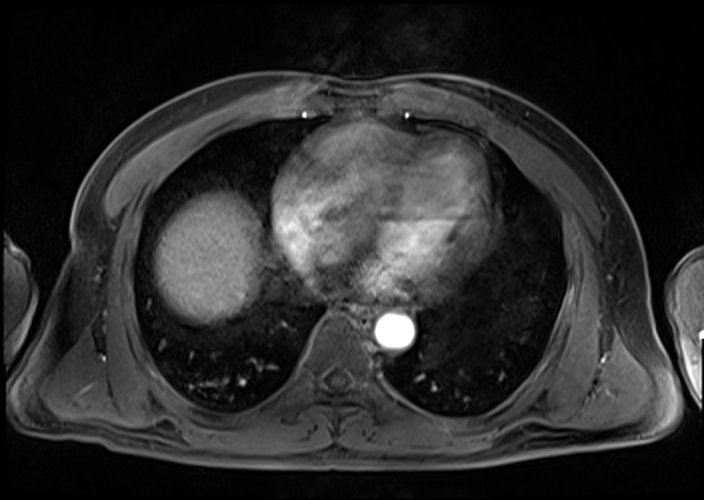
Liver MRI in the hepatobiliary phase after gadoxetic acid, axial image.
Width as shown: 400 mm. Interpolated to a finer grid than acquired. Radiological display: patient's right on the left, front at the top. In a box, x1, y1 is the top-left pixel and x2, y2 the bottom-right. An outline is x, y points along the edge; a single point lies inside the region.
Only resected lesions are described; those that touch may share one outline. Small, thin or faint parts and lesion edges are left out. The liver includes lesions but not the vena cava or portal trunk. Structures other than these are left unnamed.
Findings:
- Liver: outline 218,196 239,202 249,218 249,233 257,252 257,279 253,291 233,311 196,317 168,299 158,275 158,250 166,230 182,212